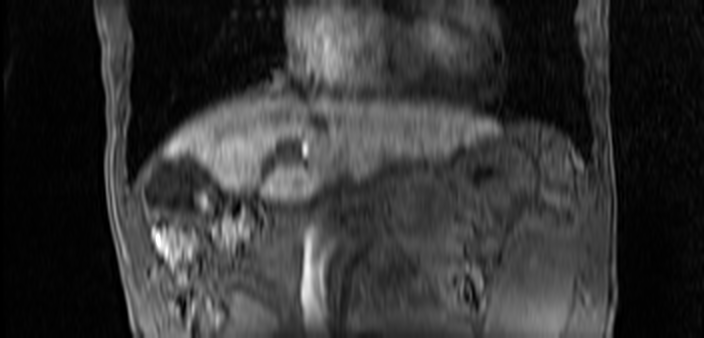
Liver MRI in the hepatobiliary phase after gadoxetic acid, coronal reconstruction from the axial series.
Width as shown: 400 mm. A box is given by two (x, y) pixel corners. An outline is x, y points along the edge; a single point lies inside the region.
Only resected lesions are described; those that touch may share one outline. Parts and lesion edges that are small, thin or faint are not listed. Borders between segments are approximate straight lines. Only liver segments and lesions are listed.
Segment II (left lateral section, superior) lies at outline (313, 100) (376, 100) (379, 106) (466, 106) (469, 111) (494, 116) (501, 125) (490, 136) (467, 136) (459, 143) (457, 151) (450, 153) (312, 152) (312, 128) (316, 125). Segment III (left lateral section, inferior) lies at outline (311, 153) (402, 153) (403, 157) (387, 157) (370, 179) (336, 179) (334, 184) (321, 189) (314, 200) (267, 200) (262, 194) (262, 175) (290, 174). Segment IV (left medial section) lies at outline (245, 100) (310, 100) (315, 125) (311, 128) (309, 157) (303, 157) (290, 173) (263, 173) (257, 194) (228, 194) (192, 157) (162, 157) (166, 151) (164, 143) (180, 127) (228, 127) (230, 122) (224, 117) (231, 111) (238, 111). Segment VIII (right anterior section, superior) lies at outline (215, 106) (239, 106) (239, 109) (231, 110) (223, 117) (224, 121) (229, 122) (228, 126) (180, 126) (178, 131) (174, 131) (181, 121) (191, 121) (199, 111) (212, 111).
No resected lesion lies on this slice.